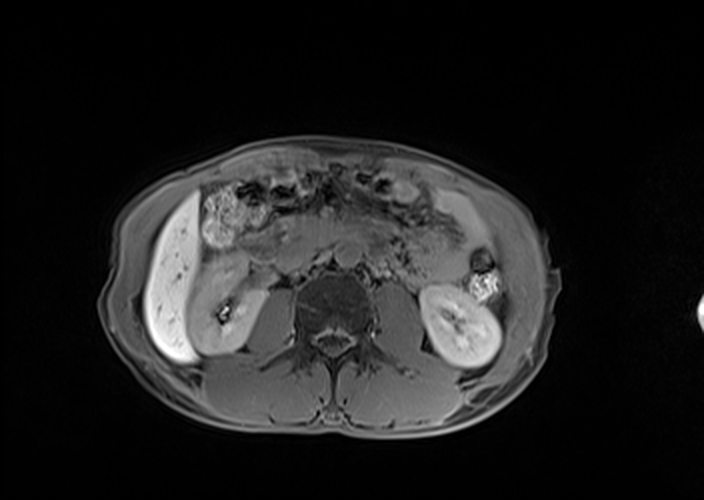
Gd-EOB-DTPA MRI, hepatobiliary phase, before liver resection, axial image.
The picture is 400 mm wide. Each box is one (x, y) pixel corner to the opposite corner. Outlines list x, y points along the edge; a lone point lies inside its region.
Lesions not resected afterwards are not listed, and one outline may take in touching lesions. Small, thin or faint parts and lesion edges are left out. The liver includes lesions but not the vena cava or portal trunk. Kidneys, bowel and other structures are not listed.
The liver lies at outline 192,196 197,196 197,261 185,298 183,327 195,355 189,361 182,361 170,357 154,341 146,315 146,292 160,236 176,210. The right back muscle group (paraspinal) is seen at outline 286,360 297,364 291,370 294,374 300,370 313,372 316,368 327,370 329,399 309,421 242,423 228,419 216,407 210,395 210,386 214,382 233,380 234,376 265,374 272,366. The left back muscle group (paraspinal) occupies outline 372,356 381,356 414,380 431,378 459,388 461,399 457,409 449,417 431,423 358,425 338,395 340,372 344,366 351,366 363,376 372,367.
No resected lesion lies on this slice.